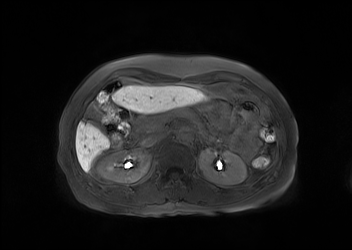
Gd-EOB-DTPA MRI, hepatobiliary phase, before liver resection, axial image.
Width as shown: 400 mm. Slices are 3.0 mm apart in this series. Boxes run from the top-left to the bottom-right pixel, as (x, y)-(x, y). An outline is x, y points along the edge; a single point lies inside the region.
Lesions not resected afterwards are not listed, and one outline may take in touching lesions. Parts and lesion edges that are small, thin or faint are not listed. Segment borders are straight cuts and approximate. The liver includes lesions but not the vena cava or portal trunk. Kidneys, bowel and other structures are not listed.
{"liver": "(76, 123)-(108, 171) and (112, 86)-(205, 112)", "right paraspinal musculature": "(149, 193)", "left paraspinal musculature": "(199, 193)"}
No lesion that was later resected is cut by this slice.